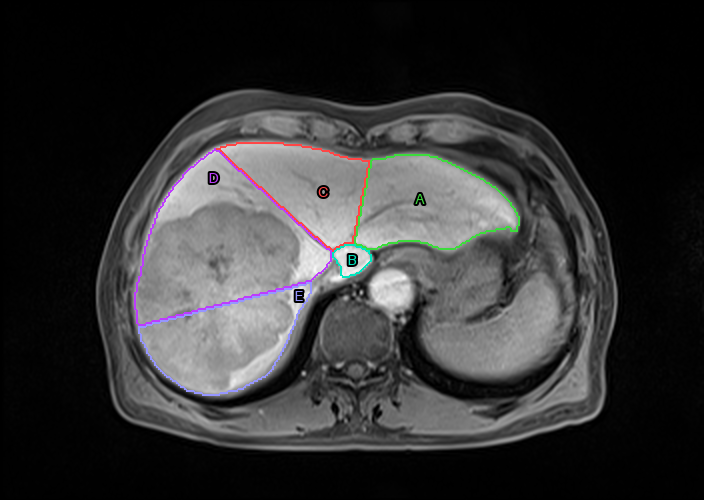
Hepatobiliary-phase MRI of the liver with Gd-EOB-DTPA, transverse slice, with regions outlined and lettered.
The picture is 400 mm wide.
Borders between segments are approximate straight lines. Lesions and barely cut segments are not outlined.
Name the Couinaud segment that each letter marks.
A: segment 2
B: segment 1
C: segment 4
D: segment 8
E: segment 7